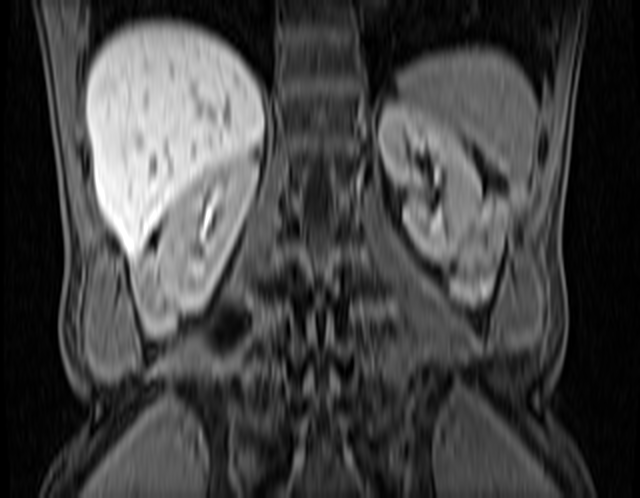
Gadoxetic acid (Gd-EOB-DTPA) enhanced liver MRI, hepatobiliary phase, coronal reformatted image.
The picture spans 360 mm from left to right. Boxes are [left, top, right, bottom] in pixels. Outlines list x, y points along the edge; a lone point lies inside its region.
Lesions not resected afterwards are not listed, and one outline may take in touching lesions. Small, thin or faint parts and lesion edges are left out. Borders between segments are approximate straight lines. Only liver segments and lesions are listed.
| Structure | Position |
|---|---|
| segment VI (right posterior section, inferior) | (137, 174) |
| segment VII (right posterior section, superior) | (159, 77) |
No lesion that was later resected is cut by this slice.